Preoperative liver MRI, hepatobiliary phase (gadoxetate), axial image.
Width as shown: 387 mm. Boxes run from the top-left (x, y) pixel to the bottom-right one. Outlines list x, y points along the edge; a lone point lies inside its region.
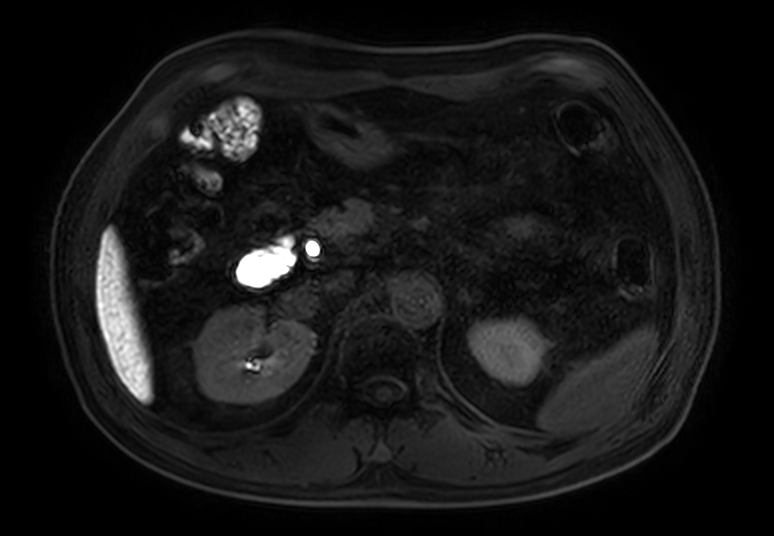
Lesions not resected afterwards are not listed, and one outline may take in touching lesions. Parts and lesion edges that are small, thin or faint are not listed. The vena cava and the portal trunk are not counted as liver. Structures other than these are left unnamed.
{"liver": "outline 108,230 113,230 117,234 123,252 123,291 121,293 127,313 133,322 135,343 143,360 143,373 145,374 143,399 136,399 128,393 124,389 124,384 116,377 110,354 104,343 104,334 100,329 98,262 104,243 104,234", "spleen": "outline 642,328 657,332 657,347 625,405 593,429 542,429 542,402 564,381 566,372 599,358 626,334", "right paraspinal musculature": "(214, 398) to (373, 477)", "left paraspinal musculature": "(388, 400) to (543, 479)"}